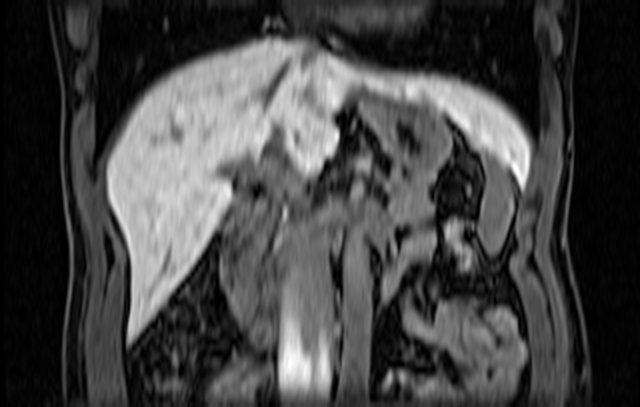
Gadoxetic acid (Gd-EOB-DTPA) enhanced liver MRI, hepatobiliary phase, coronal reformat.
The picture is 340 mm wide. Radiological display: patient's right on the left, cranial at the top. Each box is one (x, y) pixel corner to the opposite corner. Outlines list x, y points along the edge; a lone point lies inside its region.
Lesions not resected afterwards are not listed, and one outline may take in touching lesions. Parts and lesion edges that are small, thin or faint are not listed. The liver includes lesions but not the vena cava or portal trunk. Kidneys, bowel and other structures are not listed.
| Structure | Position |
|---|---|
| liver | outline 259,40 288,40 305,57 339,57 362,73 434,73 486,90 525,137 527,179 521,186 514,165 452,112 353,84 331,114 337,145 318,169 296,168 279,123 256,157 215,171 227,207 129,338 130,250 108,196 116,142 159,79 |
| spleen | outline 481,147 493,158 501,159 503,173 511,182 511,207 507,210 507,224 496,253 488,252 480,235 480,221 488,190 |
No lesion that was later resected is cut by this slice.